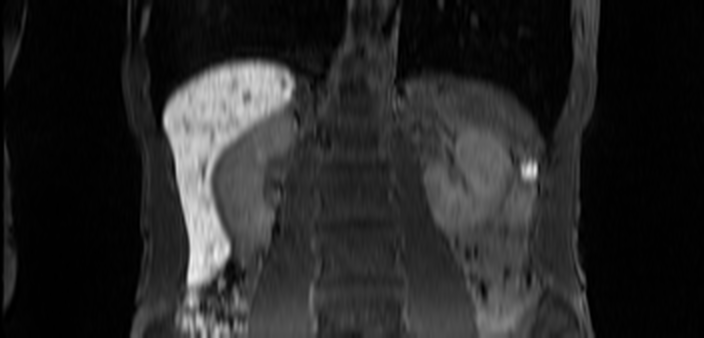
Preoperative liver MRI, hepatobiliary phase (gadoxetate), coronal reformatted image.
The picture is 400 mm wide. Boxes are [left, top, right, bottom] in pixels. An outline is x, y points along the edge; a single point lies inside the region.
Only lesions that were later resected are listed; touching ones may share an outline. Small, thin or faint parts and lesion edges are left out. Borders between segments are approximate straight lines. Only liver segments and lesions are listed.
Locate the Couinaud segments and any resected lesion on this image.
S6 occupies outline 165,126 249,127 248,131 239,131 231,146 219,154 207,186 213,204 221,212 219,220 227,233 231,252 219,265 217,273 204,284 188,283 188,228 172,143. S7 lies at [164, 58, 293, 126].
No resected lesion lies on this slice.